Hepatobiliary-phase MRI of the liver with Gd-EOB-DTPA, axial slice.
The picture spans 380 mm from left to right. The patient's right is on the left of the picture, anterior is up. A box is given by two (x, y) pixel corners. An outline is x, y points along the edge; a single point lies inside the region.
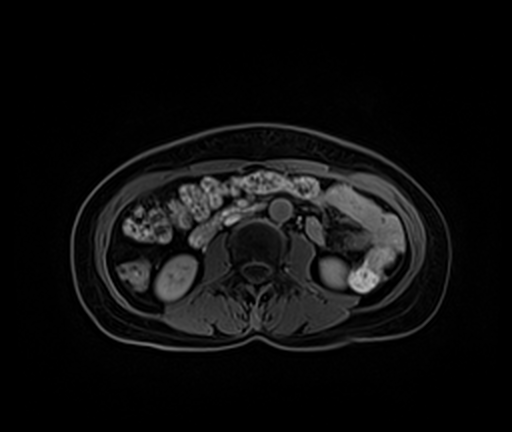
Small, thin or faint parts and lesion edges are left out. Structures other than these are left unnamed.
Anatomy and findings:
- Right back muscle group (paraspinal): outline (202, 294) (224, 298) (231, 296) (236, 302) (243, 304) (243, 329) (239, 333) (224, 333) (215, 323) (210, 323) (213, 330) (211, 335) (194, 335) (164, 323) (166, 314) (186, 302) (197, 300)
- Left back muscle group (paraspinal): outline (288, 296) (315, 296) (324, 302) (333, 302) (345, 308) (349, 317) (315, 333) (304, 331) (308, 323) (304, 321) (291, 333) (276, 335) (268, 327) (268, 304)